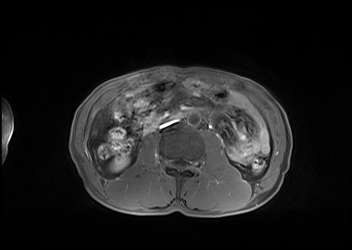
Gd-EOB-DTPA MRI, hepatobiliary phase, before liver resection, axial image.
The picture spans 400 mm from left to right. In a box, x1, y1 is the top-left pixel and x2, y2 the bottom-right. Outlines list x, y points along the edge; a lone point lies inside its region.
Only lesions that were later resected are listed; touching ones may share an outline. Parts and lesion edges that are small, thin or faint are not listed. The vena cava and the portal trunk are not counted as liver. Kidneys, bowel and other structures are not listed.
The right paraspinal musculature lies at outline 157,166 161,169 160,175 169,178 174,186 173,194 169,202 165,205 126,206 116,202 108,195 107,189 112,182 128,181 132,178 149,172. The left paraspinal musculature occupies outline 201,173 215,180 242,181 249,188 249,195 241,206 235,206 233,208 190,208 184,198 183,187 187,181 199,178.
No resected lesion lies on this slice.